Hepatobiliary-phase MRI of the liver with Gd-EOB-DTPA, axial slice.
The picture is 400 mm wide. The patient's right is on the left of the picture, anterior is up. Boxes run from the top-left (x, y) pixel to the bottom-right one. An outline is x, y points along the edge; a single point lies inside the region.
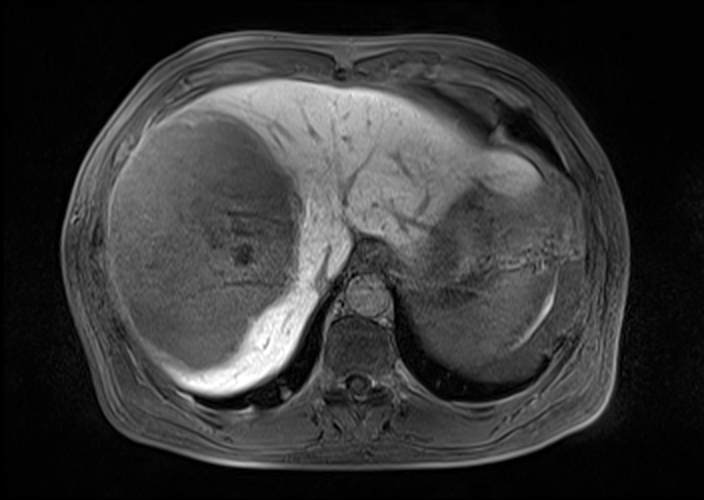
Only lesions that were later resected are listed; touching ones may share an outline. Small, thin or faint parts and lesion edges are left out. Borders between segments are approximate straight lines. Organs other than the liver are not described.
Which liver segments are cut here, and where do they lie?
Couinaud segment I: outline 334,220 343,222 349,228 351,247 337,273 330,275 326,267 328,252 316,239 316,232 322,224. Couinaud segment II lies at outline 356,90 407,100 451,122 482,150 521,158 533,168 535,185 519,193 506,193 481,179 474,181 425,228 423,239 411,251 381,235 348,227 338,219 338,196 356,117 and box (518, 272) to (557, 345). Couinaud segment IV lies at outline 270,80 293,80 355,90 355,117 339,184 337,219 333,221 322,223 318,219 242,89 242,86. Couinaud segment VII: outline 316,272 311,285 317,299 291,353 271,373 241,389 212,393 180,381 162,365 164,360. Couinaud segment VIII: outline 238,86 321,222 315,239 323,246 325,259 315,273 160,363 150,353 122,307 110,257 112,190 128,161 128,154 154,122 206,94. Hepatic lesion: (112, 108) to (303, 369), located in Couinaud segment VIII, longest diameter 149 mm here, hypointense relative to the liver.